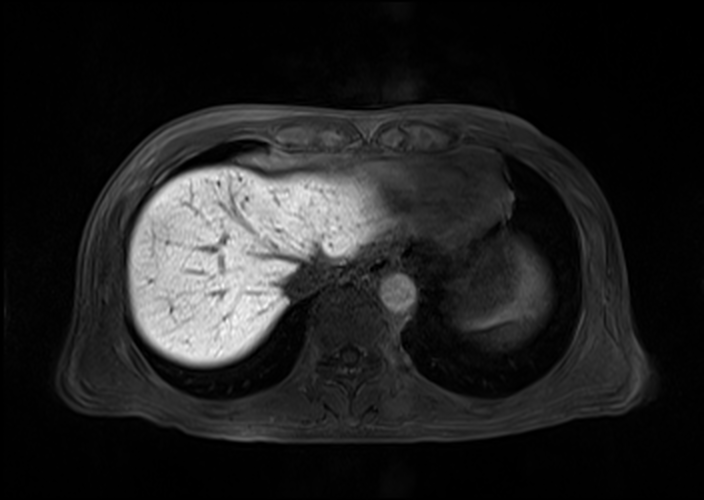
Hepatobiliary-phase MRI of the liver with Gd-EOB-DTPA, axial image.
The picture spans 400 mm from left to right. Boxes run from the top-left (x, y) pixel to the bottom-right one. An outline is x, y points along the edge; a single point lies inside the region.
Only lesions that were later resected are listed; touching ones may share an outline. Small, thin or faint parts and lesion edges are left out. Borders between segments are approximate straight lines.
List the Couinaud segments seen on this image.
Segments II, IV, VII and VIII.
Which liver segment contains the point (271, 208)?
Segment IV.
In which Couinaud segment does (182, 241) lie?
Segment VIII.
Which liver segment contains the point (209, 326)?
Segment VII.